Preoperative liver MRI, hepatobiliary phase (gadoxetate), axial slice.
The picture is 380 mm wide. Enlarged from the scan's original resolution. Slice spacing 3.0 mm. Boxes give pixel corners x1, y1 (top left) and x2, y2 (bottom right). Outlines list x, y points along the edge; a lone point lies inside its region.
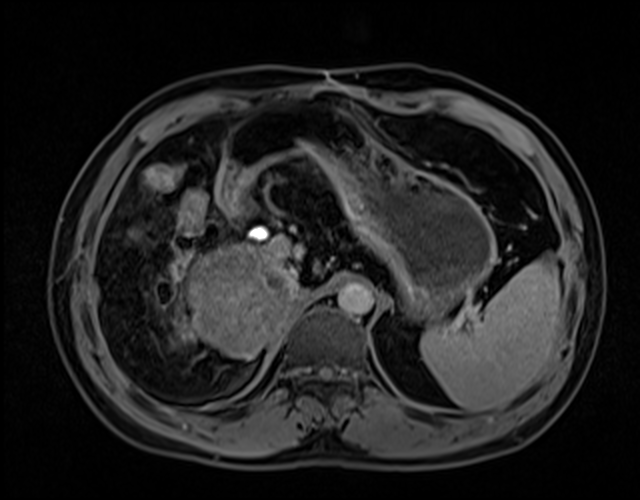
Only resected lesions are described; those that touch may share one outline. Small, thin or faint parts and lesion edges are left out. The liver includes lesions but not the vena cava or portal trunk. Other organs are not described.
Spleen: x1=422 y1=258 x2=555 y2=407. The lesion lies at x1=186 y1=244 x2=311 y2=361, 75 mm across on this slice.